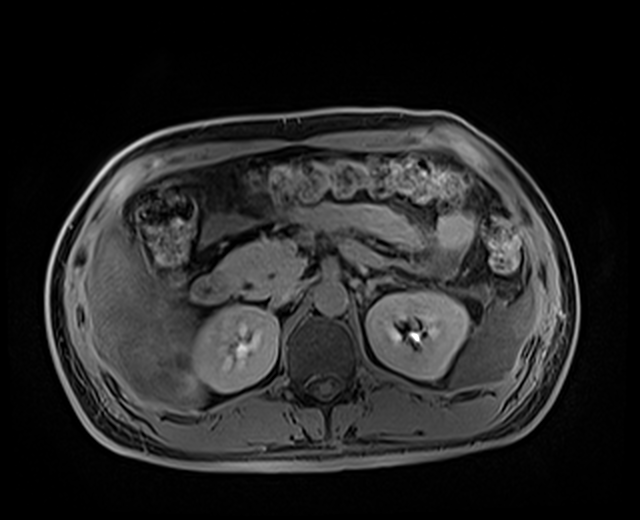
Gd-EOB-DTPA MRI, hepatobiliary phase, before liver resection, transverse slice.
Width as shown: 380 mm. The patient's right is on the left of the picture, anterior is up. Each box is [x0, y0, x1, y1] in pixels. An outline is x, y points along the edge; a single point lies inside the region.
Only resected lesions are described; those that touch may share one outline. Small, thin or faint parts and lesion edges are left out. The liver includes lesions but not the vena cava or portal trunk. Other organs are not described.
The liver is seen at (122, 309). The spleen lies at outline 494,300 505,302 507,307 491,325 485,328 485,331 479,336 477,343 473,346 469,357 465,360 461,371 450,381 464,352 470,347 470,340 476,328 484,321 484,314 490,302. Right back muscle group (paraspinal): [158, 398, 321, 449]. The left back muscle group (paraspinal) is seen at [334, 390, 497, 439]. The hepatic lesion occupies outline 114,256 133,266 151,303 181,348 187,387 173,399 158,395 147,381 138,381 132,375 120,352 106,339 92,315 88,276 102,262, measuring 92 mm on this slice.